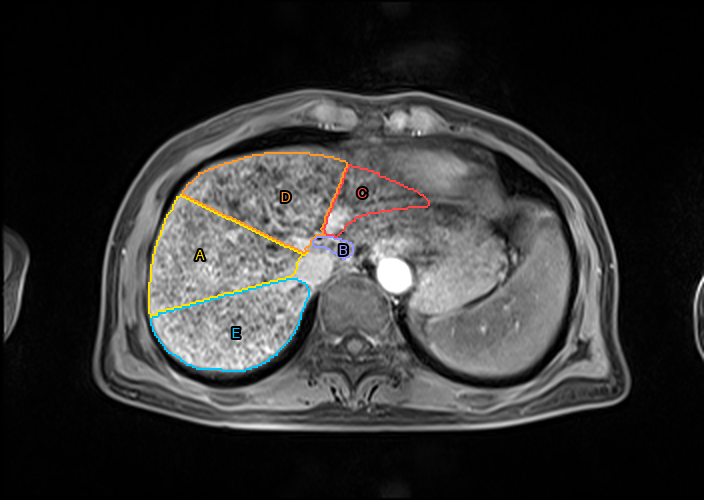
Gd-EOB-DTPA MRI, hepatobiliary phase, before liver resection, transverse slice, with regions outlined and lettered.
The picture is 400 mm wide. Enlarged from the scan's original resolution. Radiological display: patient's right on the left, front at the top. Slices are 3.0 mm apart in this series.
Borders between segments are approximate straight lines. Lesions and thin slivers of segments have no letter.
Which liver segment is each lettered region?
A: segment 8
B: segment 1
C: segment 2
D: segment 4
E: segment 7